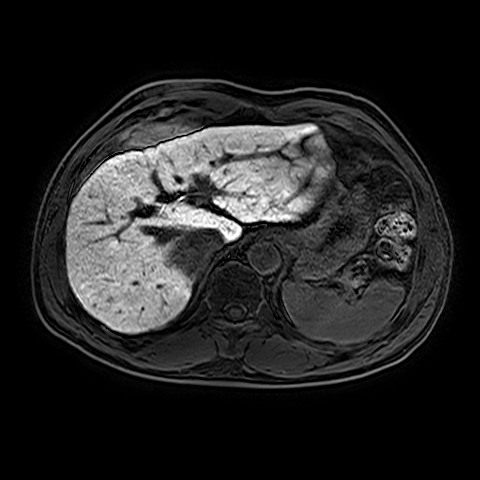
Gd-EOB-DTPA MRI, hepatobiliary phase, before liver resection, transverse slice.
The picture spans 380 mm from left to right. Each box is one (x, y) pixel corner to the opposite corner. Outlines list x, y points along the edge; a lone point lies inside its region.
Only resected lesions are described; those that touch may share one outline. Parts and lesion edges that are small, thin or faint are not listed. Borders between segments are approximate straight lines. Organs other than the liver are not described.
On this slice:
- S1: (230, 229)
- S3: (257, 170)
- S4: (179, 159)
- S7: (132, 288)
- S8: (110, 205)
- Hepatic lesion: (168, 239) to (209, 278); lying in S7; longest diameter 35 mm here; hypointense relative to the liver